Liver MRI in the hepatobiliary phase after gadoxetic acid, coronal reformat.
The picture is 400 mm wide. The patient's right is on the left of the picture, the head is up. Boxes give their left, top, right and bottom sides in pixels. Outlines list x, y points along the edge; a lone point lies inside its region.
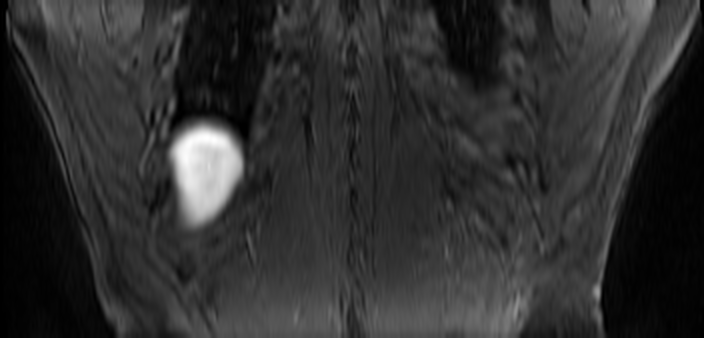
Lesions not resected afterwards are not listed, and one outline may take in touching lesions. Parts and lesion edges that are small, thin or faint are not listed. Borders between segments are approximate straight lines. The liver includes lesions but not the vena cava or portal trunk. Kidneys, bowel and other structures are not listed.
The liver lies at outline (197, 127) (212, 127) (215, 132) (224, 132) (241, 159) (229, 194) (204, 221) (193, 221) (188, 215) (174, 157) (176, 143).